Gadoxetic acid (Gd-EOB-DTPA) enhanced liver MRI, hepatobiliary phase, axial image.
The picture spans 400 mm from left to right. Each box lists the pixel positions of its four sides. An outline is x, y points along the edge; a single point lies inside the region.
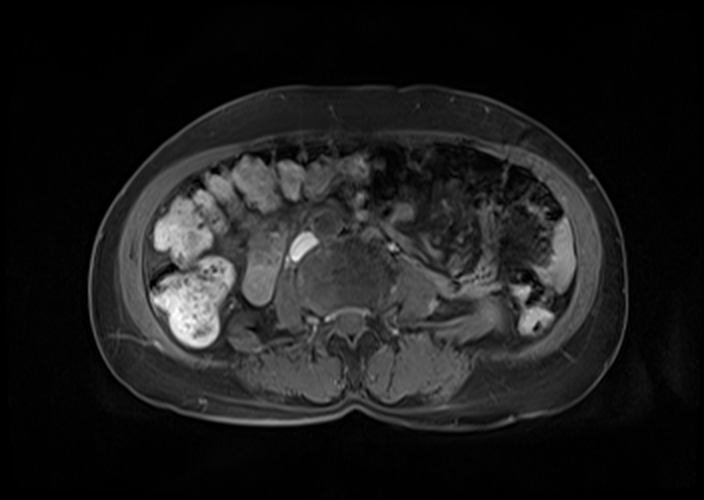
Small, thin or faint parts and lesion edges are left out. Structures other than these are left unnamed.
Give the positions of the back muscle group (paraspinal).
The right back muscle group (paraspinal) lies at outline (310, 330) (317, 330) (347, 356) (349, 373) (333, 397) (314, 399) (297, 387) (293, 397) (274, 395) (240, 375) (238, 368) (252, 358) (275, 352). The left back muscle group (paraspinal) is seen at outline (396, 322) (417, 322) (424, 338) (441, 338) (450, 346) (467, 350) (475, 360) (475, 371) (461, 387) (439, 397) (420, 397) (422, 392) (414, 389) (399, 399) (386, 399) (370, 383) (370, 360) (372, 348) (384, 341).